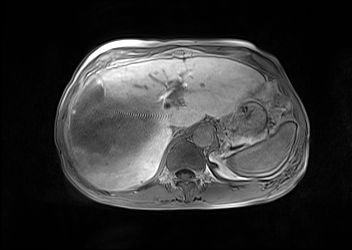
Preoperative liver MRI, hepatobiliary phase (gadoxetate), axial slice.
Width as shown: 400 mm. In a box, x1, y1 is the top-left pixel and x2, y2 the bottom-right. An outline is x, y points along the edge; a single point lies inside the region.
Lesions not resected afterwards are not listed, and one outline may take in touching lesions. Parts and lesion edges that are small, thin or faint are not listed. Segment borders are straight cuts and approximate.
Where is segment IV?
Outline 169,58 185,58 188,98 188,103 185,103 183,96 187,90 187,87 178,80 173,81 168,90 168,96 178,105 172,111 119,65.
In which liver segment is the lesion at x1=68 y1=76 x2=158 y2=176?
Segment VIII with extension into segment VII.
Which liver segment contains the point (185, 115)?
Segment I.
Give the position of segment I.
Outline 182,104 192,105 202,114 203,117 200,119 199,121 195,122 187,127 173,125 171,115 172,112 177,106.
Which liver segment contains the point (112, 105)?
Segment VIII.
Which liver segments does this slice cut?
Segments I, II, IV, VII and VIII.